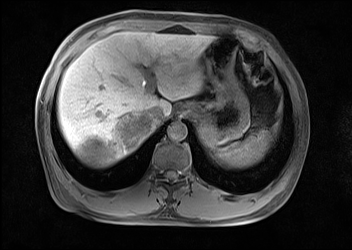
Liver MRI in the hepatobiliary phase after gadoxetic acid, axial slice.
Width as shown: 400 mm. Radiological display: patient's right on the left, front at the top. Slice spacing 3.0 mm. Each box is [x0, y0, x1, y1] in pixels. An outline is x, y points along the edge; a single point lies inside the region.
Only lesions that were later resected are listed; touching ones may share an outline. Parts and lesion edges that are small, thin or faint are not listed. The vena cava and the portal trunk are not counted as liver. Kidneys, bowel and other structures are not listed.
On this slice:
- Liver: outline 119,32 203,35 216,36 216,38 201,51 197,58 201,73 199,89 191,95 170,100 171,110 168,115 164,115 157,106 149,107 146,111 160,119 160,124 157,125 128,155 106,166 95,167 80,159 63,133 58,111 59,94 63,79 71,64 90,46
- Spleen: outline 263,136 267,137 267,145 265,146 262,155 258,159 243,164 226,163 222,159 222,154 227,152 228,150 236,148 249,138 258,138
- Lesion: outline 138,113 150,114 153,118 154,127 136,145 131,153 124,157 109,159 102,165 92,165 80,159 76,150 81,142 95,135 107,144 113,136 112,132 116,126 116,121 129,114; measuring 96 mm on this slice; darker than the surrounding parenchyma